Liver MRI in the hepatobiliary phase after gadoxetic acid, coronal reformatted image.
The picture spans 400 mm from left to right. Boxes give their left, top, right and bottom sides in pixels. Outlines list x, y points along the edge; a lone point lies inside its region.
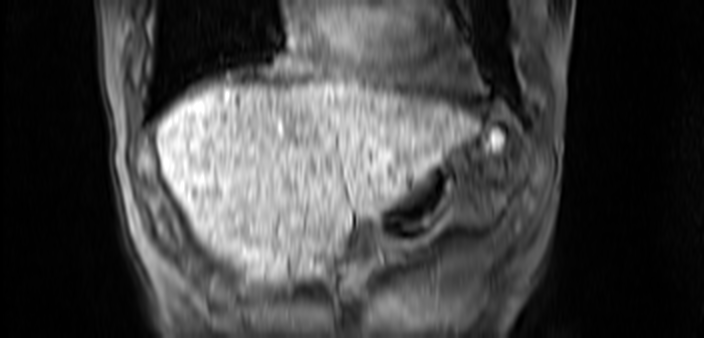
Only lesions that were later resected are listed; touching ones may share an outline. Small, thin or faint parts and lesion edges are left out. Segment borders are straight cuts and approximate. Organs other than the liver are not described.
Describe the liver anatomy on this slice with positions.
Couinaud segment II: outline (290, 85) (383, 85) (407, 100) (478, 116) (481, 135) (464, 147) (335, 147) (338, 138) (332, 133) (346, 125) (336, 112) (350, 107) (337, 105) (338, 96) (330, 89). Couinaud segment III: outline (333, 147) (463, 151) (457, 157) (445, 157) (423, 180) (412, 200) (387, 210) (384, 216) (374, 216) (366, 231) (355, 231) (348, 186) (340, 178) (340, 159) (330, 157). Couinaud segment IV lies at outline (232, 85) (330, 90) (349, 107) (335, 112) (345, 125) (331, 133) (329, 157) (339, 159) (353, 226) (316, 279) (292, 279) (244, 225) (262, 207) (248, 204) (224, 167) (218, 133) (228, 130) (228, 107) (216, 90). Couinaud segment V lies at outline (245, 200) (261, 209) (251, 210) (251, 220) (243, 225) (257, 233) (255, 241) (263, 244) (267, 257) (287, 270) (288, 284) (235, 279) (240, 270) (214, 252) (202, 252) (206, 244) (192, 236) (186, 212) (176, 204). Couinaud segment VIII: outline (205, 90) (222, 95) (227, 107) (227, 130) (217, 133) (217, 141) (223, 167) (235, 175) (233, 188) (243, 191) (244, 200) (173, 200) (160, 178) (160, 122) (176, 120) (166, 112) (177, 100).
No resected lesion lies on this slice.